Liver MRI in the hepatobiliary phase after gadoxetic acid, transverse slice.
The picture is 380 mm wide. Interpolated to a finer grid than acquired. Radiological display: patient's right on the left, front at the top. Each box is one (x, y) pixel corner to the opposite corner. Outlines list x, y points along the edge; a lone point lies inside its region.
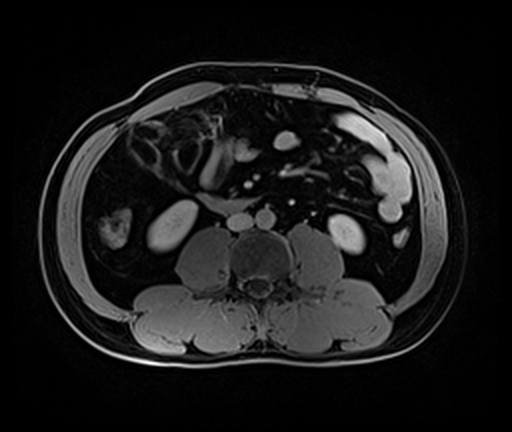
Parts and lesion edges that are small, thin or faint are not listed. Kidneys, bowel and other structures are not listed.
The right back muscle group (paraspinal) occupies outline 178,302 243,306 251,316 247,326 251,332 249,343 240,345 235,351 208,351 196,347 191,341 185,344 183,353 150,351 136,339 136,320 140,316 169,308. The left back muscle group (paraspinal) occupies outline 294,300 315,300 334,306 377,308 389,318 391,333 371,349 344,351 342,342 334,339 331,345 317,353 292,351 287,345 274,341 270,310 289,306.